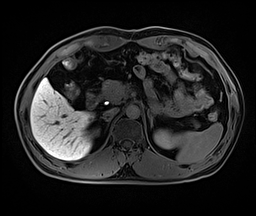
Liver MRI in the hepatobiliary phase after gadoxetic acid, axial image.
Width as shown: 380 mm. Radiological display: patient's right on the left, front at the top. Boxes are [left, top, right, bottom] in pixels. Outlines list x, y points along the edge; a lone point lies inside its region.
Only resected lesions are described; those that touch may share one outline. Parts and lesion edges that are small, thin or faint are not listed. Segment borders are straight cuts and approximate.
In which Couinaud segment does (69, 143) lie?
S6.
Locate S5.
Outline 44,78 47,79 51,87 62,96 67,102 68,105 75,111 88,113 90,115 88,118 88,121 33,132 30,119 31,105 34,95 41,81.
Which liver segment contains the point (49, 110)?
S5.
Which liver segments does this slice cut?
S5 and S6.